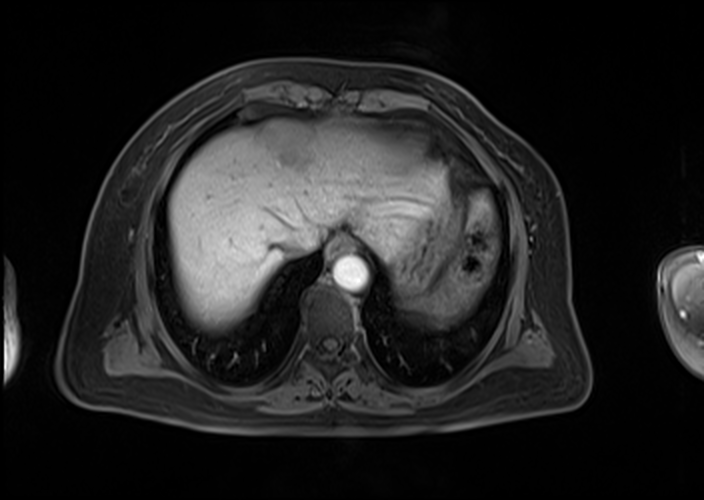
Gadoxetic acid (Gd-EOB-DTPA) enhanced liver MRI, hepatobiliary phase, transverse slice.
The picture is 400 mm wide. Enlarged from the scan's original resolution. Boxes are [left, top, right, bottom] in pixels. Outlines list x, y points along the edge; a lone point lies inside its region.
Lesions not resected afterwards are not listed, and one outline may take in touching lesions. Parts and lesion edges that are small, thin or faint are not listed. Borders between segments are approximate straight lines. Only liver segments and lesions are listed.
Segment II (left lateral section, superior) lies at (332, 166). Segment IV (left medial section) is seen at (266, 166). Segment VII (right posterior section, superior) lies at (219, 287). Segment VIII (right anterior section, superior) lies at (207, 215). Focal liver lesion: [262, 122, 305, 165], lying in segment IV, 29 mm across on this slice, darker than the surrounding parenchyma.